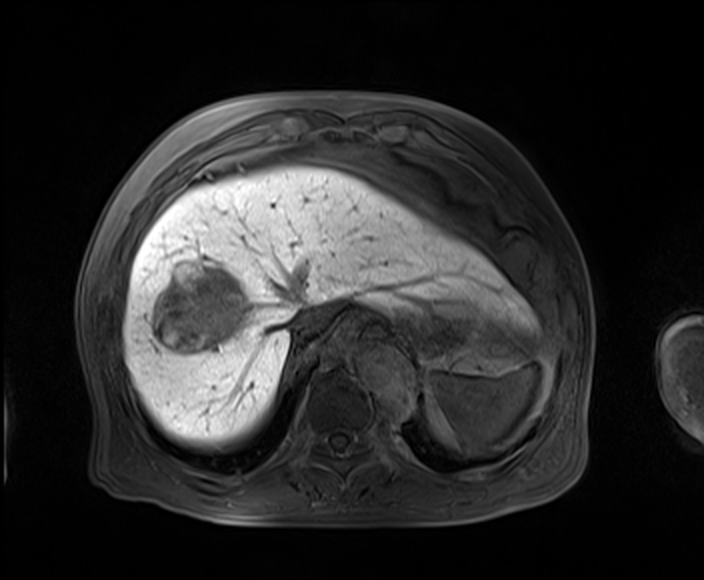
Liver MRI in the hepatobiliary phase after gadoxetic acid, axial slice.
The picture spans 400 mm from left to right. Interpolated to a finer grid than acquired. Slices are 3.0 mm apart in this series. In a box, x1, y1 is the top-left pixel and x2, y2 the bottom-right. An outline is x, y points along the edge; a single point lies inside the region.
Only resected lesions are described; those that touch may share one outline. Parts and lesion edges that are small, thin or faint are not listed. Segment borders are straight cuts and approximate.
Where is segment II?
Outline 296,166 317,166 351,174 387,194 414,218 481,254 533,310 537,337 530,337 515,325 477,317 444,317 427,307 380,309 347,293 323,303 312,303 308,299 308,252.
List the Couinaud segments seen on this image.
Segments II, IV, VII and VIII.
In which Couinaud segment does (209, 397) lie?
Segment VII.
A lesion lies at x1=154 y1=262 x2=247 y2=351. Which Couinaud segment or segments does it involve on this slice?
Segment VIII.
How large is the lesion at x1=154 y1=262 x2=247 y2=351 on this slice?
About 57 mm.